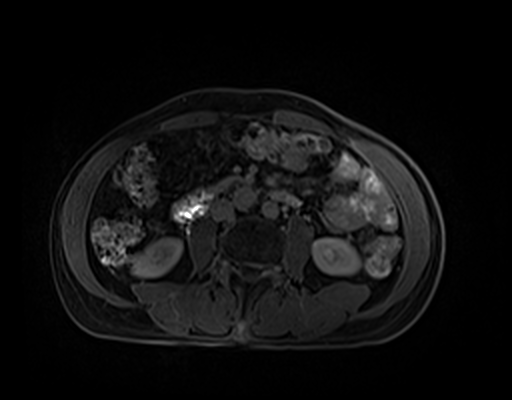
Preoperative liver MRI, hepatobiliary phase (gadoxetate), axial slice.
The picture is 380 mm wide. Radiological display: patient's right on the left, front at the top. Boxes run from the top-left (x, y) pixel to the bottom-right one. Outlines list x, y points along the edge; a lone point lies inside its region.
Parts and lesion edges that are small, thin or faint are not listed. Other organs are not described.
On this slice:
- Right back muscle group (paraspinal): outline 192,288 209,288 212,300 216,299 218,288 235,294 235,321 229,333 210,333 199,327 192,327 189,333 170,333 150,317 150,308 153,308 158,300
- Left back muscle group (paraspinal): outline 294,288 322,304 341,308 345,312 345,323 321,337 298,337 293,331 286,331 285,335 256,333 252,327 252,310 258,303 258,298 270,290 275,290 283,302